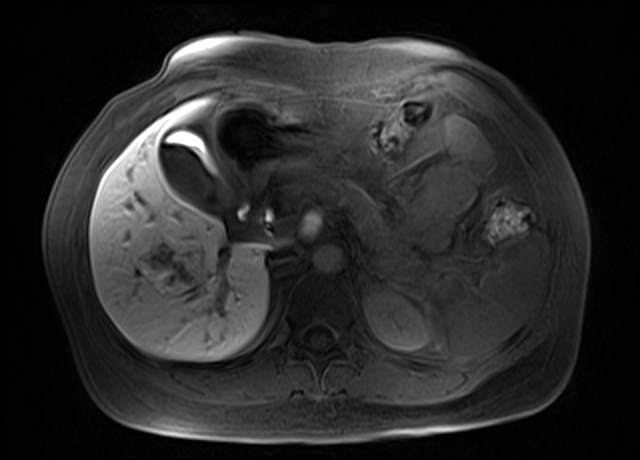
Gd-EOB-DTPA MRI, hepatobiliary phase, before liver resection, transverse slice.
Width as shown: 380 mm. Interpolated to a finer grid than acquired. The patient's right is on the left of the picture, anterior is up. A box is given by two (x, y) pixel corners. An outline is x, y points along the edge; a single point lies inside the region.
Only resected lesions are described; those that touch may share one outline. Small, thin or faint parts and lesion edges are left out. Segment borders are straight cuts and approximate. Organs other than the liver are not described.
{"segment IV (left medial section)": "outline (190, 102) (203, 103) (189, 117) (186, 117) (181, 121) (176, 121) (167, 127) (156, 127) (156, 124) (160, 120) (163, 120) (168, 114) (171, 114) (174, 110) (177, 110) (178, 108) (189, 104)", "segment V (right anterior section, inferior)": "outline (146, 128) (161, 130) (161, 135) (155, 140) (157, 159) (171, 191) (223, 226) (215, 271) (194, 271) (181, 261) (92, 263) (90, 216) (98, 186) (108, 168) (144, 135) and outline (236, 246) (251, 246) (255, 250) (255, 253) (261, 258) (263, 275) (250, 277) (241, 273) (228, 273) (226, 271) (226, 266) (232, 257) (232, 250)", "segment VI (right posterior section, inferior)": "outline (100, 262) (181, 262) (194, 272) (224, 276) (241, 274) (250, 278) (265, 276) (265, 313) (255, 333) (241, 347) (223, 357) (176, 359) (158, 355) (132, 343) (104, 309) (92, 271) (92, 264)", "liver lesion": "outline (160, 242) (167, 242) (176, 248) (183, 246) (199, 254) (197, 281) (182, 285) (175, 291) (162, 293) (140, 273) (136, 263) (138, 256); located in segments V and VI; longest diameter 39 mm here"}